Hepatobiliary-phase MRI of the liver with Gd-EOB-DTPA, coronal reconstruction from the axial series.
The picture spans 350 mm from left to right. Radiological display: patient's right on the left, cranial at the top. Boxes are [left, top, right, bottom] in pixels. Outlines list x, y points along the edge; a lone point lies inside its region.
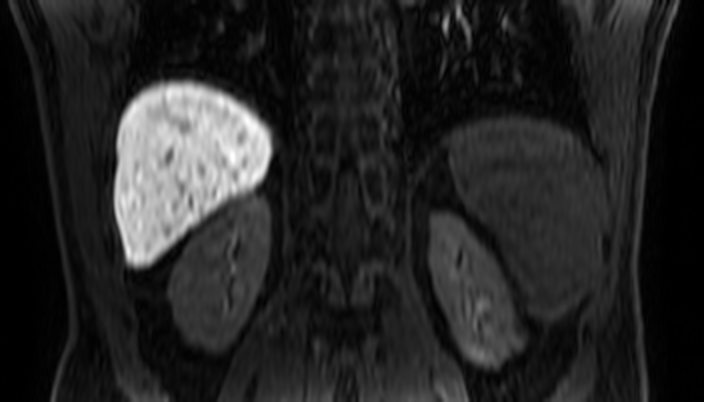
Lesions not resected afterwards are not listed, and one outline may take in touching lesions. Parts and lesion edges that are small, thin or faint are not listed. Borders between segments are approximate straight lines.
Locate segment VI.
Outline 265,132 271,149 267,167 248,192 235,196 232,204 217,204 151,264 130,264 114,207 120,133.
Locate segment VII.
Outline 157,84 202,84 214,92 224,92 243,105 265,131 120,132 122,117 132,101.
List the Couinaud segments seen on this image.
Segments VI and VII.
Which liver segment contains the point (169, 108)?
Segment VII.